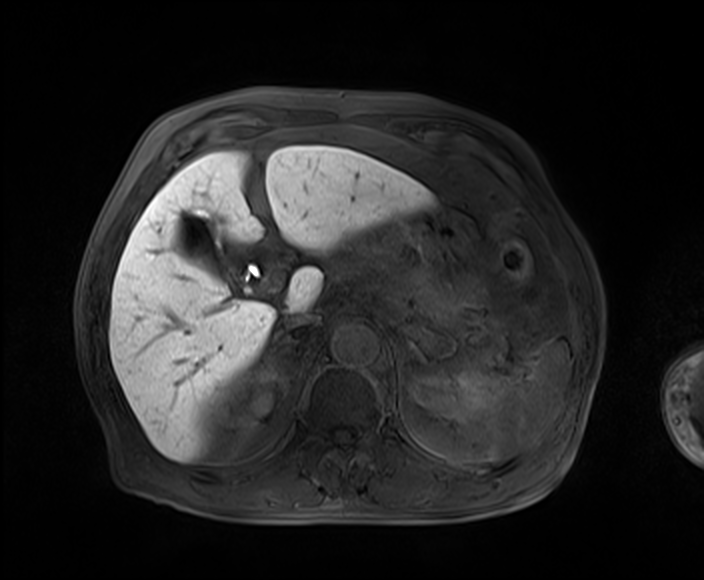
Gadoxetic acid (Gd-EOB-DTPA) enhanced liver MRI, hepatobiliary phase, axial slice.
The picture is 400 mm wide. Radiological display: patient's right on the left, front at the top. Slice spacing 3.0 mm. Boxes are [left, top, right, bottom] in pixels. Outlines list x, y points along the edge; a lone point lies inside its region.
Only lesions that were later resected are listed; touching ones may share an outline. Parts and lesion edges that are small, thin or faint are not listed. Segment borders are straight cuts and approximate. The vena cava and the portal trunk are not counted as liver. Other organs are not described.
The liver lies at [110, 150, 275, 461] and [266, 144, 435, 253] and [286, 266, 325, 311]. Spleen: outline 550,348 557,348 565,358 565,381 561,382 557,407 553,408 551,419 543,424 541,431 502,453 498,451 502,410 516,395 520,384 526,381 526,376 532,373 542,352.
This slice passes through no resected lesion.